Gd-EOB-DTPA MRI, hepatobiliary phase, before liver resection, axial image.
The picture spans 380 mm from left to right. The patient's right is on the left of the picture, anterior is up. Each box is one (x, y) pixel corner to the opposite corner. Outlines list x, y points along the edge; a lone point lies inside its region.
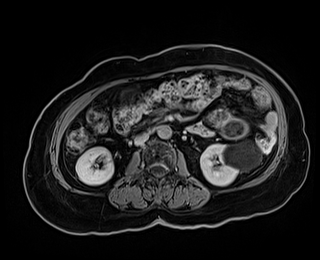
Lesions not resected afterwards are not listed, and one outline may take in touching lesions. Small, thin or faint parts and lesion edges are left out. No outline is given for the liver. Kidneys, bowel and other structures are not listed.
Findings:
- Right paraspinal musculature: outline 148,184 152,187 153,193 151,199 146,201 146,206 143,208 135,207 130,201 125,207 122,207 120,204 115,206 108,198 111,192 126,186 137,185 143,190
- Left paraspinal musculature: outline 167,184 173,189 179,185 187,188 192,187 195,189 206,190 209,192 209,197 205,203 195,208 192,208 189,204 183,204 179,207 171,208 161,196 162,189